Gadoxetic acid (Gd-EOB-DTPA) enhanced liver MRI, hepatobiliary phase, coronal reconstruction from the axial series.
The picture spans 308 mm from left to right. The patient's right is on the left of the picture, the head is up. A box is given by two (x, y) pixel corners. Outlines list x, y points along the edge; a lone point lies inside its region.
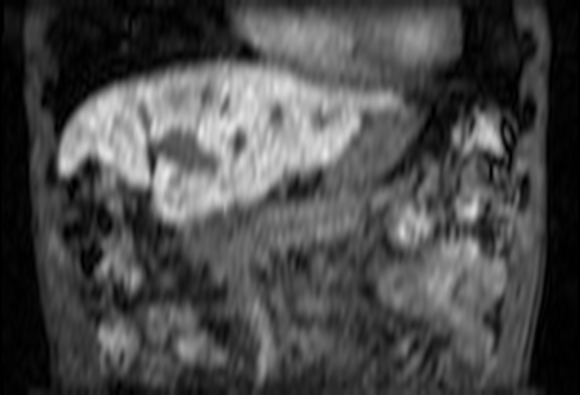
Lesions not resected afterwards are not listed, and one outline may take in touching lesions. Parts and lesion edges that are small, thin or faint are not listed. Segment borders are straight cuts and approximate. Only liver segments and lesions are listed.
Anatomy and findings:
- Segment II: (192, 66)-(397, 144)
- Segment III: (154, 145)-(341, 216)
- Segment IV: outline (183, 66) (231, 70) (211, 93) (209, 110) (194, 131) (149, 139) (148, 183) (131, 183) (98, 157) (83, 157) (62, 176) (62, 139) (81, 105) (127, 79) (150, 79) (153, 72) (180, 72)